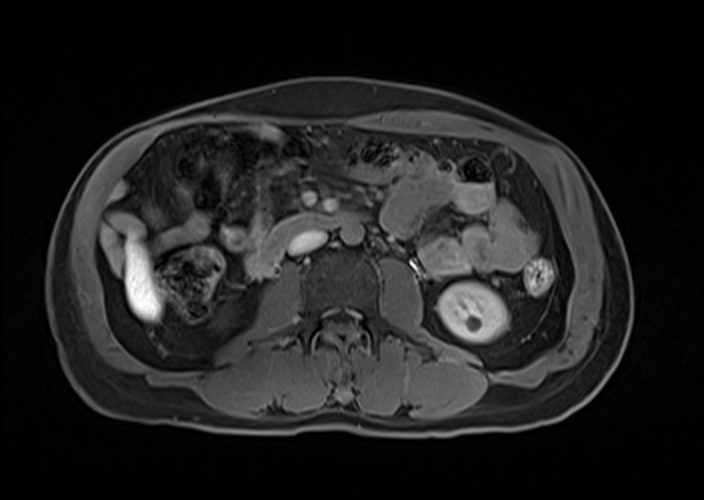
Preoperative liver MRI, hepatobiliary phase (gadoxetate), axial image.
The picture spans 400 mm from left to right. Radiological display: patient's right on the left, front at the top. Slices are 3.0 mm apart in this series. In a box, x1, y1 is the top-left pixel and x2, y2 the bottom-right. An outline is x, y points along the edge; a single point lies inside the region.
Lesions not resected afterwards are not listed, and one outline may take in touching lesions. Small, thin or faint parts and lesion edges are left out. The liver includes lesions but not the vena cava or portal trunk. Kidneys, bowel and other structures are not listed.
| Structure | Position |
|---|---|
| liver | outline 126,240 139,240 151,260 153,287 161,298 161,315 159,319 142,319 138,317 128,303 126,268 124,267 124,242 |
| right paraspinal muscle group (erector spinae) | outline 256,350 274,354 290,350 331,352 335,379 329,386 329,397 303,413 284,411 281,403 274,403 255,415 224,415 202,399 200,384 210,372 233,368 |
| left paraspinal muscle group (erector spinae) | outline 390,344 406,354 433,356 436,364 471,368 487,382 487,389 475,403 447,417 422,419 419,409 407,405 402,405 393,415 370,413 362,409 358,401 354,352 365,348 379,354 |